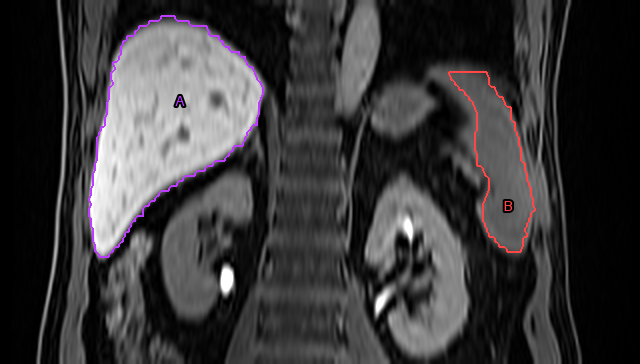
Hepatobiliary-phase MRI of the liver with Gd-EOB-DTPA, coronal reconstruction from the axial series, with lettered outlines.
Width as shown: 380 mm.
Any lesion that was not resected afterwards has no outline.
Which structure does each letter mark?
A: liver
B: spleen